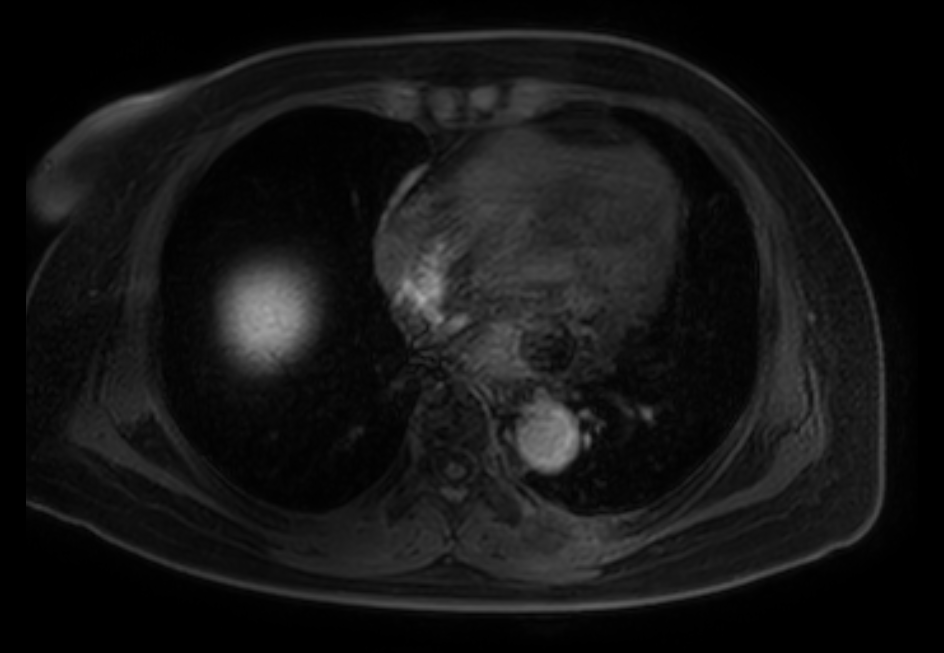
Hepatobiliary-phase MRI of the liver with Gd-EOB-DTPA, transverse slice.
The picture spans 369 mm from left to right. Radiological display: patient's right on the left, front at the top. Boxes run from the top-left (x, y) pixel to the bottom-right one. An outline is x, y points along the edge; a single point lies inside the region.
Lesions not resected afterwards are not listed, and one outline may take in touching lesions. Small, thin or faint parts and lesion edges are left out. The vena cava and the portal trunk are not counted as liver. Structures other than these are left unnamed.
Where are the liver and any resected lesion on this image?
The liver is seen at (220, 266) to (307, 358).